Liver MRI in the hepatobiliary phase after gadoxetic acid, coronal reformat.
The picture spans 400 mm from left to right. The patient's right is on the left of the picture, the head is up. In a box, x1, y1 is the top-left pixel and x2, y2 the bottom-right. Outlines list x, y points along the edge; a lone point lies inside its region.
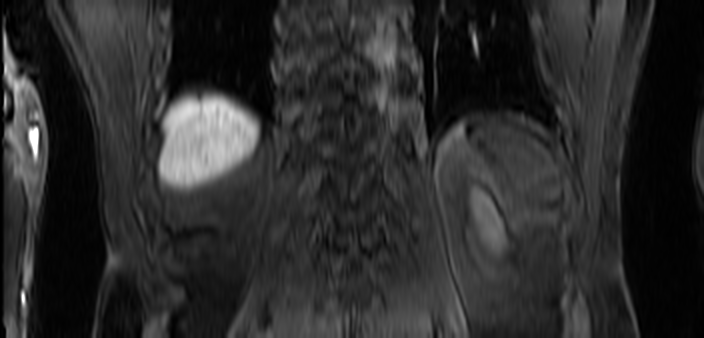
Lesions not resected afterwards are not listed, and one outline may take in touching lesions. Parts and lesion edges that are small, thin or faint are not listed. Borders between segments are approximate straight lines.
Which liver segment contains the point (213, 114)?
S7.
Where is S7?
Outline 207,95 220,95 231,106 238,106 255,122 255,131 166,131 164,122 168,112 181,100 204,100.
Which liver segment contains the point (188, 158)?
S6.
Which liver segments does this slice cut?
S6 and S7.